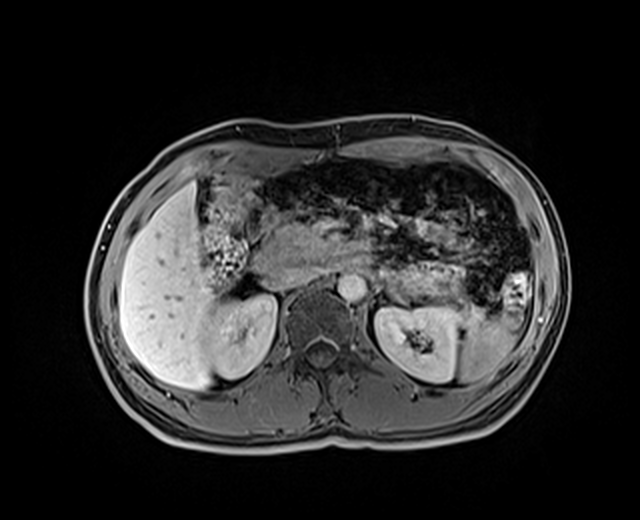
Gadoxetic acid (Gd-EOB-DTPA) enhanced liver MRI, hepatobiliary phase, transverse slice.
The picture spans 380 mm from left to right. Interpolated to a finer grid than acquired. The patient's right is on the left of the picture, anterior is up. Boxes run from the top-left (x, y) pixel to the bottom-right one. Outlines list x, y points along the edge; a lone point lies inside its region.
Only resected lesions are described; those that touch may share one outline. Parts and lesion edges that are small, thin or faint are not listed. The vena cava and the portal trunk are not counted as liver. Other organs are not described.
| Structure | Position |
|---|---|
| liver | (118, 180) to (209, 389) |
| spleen | (462, 316) to (513, 381) |
| right paraspinal musculature | (190, 376) to (319, 431) |
| left paraspinal musculature | (330, 376) to (459, 429) |